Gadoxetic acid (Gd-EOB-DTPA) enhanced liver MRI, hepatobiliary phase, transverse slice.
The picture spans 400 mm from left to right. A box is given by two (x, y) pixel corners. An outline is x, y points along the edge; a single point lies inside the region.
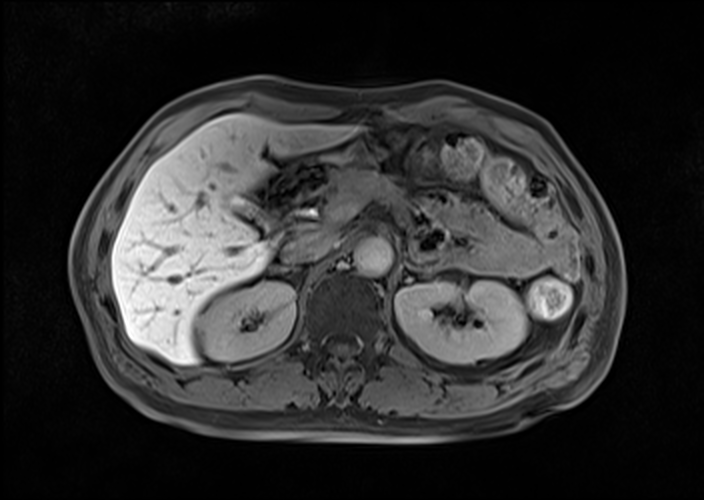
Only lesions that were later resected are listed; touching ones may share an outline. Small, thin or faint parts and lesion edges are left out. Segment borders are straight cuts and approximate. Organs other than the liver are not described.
{"segment III (left lateral section, inferior)": "outline (280, 124) (355, 124) (361, 126) (361, 129) (339, 145) (330, 145) (313, 153) (282, 157) (284, 148)", "segment IV (left medial section)": "outline (228, 114) (261, 114) (279, 124) (283, 149) (273, 160) (273, 167) (279, 171) (258, 181) (243, 194) (243, 199) (162, 157) (191, 136) (198, 126)", "segment V (right anterior section, inferior)": "outline (160, 158) (241, 198) (243, 205) (229, 210) (233, 219) (251, 228) (262, 242) (275, 247) (114, 291) (114, 240) (136, 188) (150, 166)", "segment VI (right posterior section, inferior)": "outline (272, 248) (273, 257) (259, 275) (220, 291) (201, 306) (193, 324) (193, 353) (199, 363) (176, 365) (157, 351) (136, 345) (128, 337) (116, 292)"}